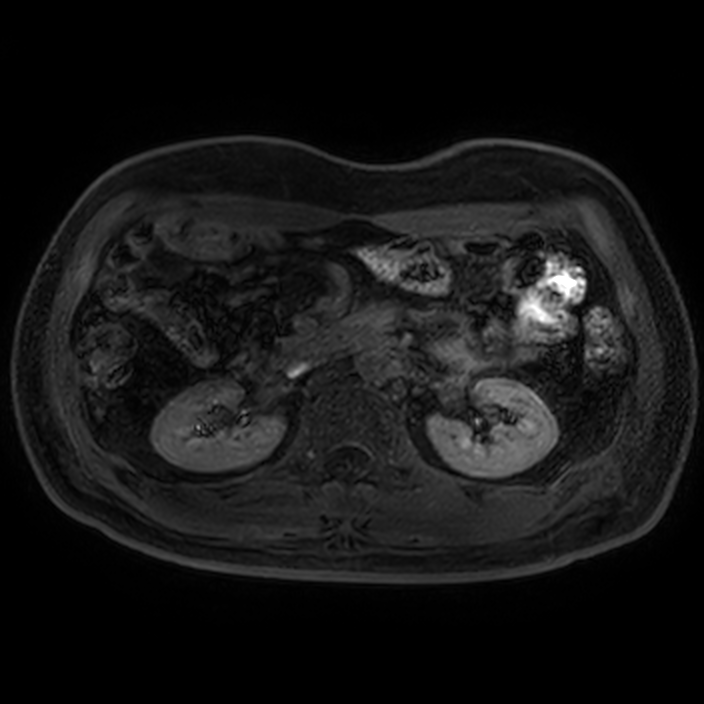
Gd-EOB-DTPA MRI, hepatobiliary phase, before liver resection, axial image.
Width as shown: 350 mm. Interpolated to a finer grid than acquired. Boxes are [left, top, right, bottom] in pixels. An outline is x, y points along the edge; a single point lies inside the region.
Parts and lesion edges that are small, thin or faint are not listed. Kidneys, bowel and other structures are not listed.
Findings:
- Right paraspinal muscle group: [150, 482, 345, 537]
- Left paraspinal muscle group: [354, 484, 551, 543]